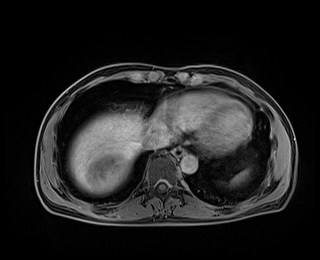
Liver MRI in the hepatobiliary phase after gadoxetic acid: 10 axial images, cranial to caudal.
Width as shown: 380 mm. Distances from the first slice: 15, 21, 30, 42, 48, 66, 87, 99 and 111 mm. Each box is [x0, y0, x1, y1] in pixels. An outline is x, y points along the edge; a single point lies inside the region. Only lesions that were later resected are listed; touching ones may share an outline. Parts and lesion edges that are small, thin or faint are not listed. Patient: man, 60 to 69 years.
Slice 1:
Cuts the liver. Focal liver lesion 1 at [85, 154, 130, 193], longest diameter 58 mm here, darker than the surrounding parenchyma.
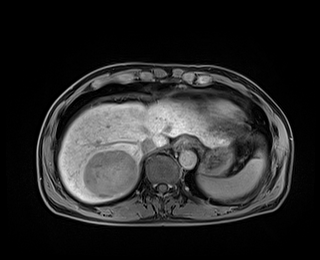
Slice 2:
Cuts the liver. Focal liver lesion 1 at [83, 150, 139, 199], 69 mm across on this slice, darker than the surrounding parenchyma.
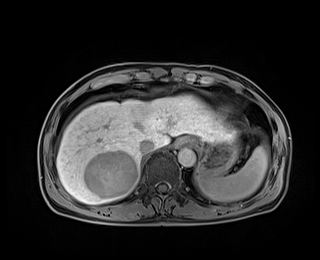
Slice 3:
Cuts the liver. Focal liver lesion 1 at [84, 150, 138, 199], longest diameter 67 mm here, hypointense to the surrounding liver.
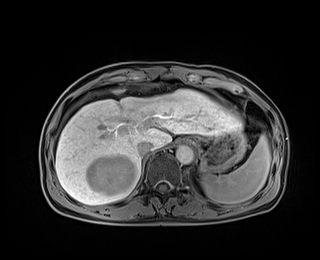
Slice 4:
Cuts the liver. Focal liver lesion 1 at [85, 154, 137, 196], longest diameter 63 mm here, hypointense to the surrounding liver.
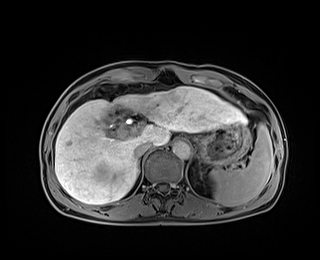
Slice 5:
Cuts the liver. Focal liver lesion 1 at [92, 159, 127, 185], longest diameter 44 mm here, hypointense relative to the liver. Focal liver lesion 2 at [164, 90, 181, 101], 20 mm across on this slice.
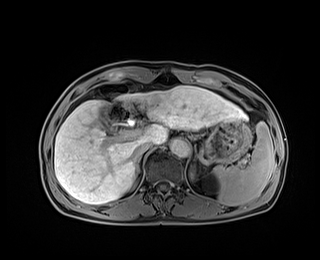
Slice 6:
Cuts the liver.
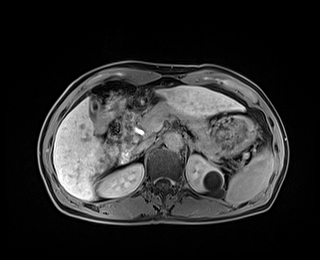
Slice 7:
Cuts the liver.
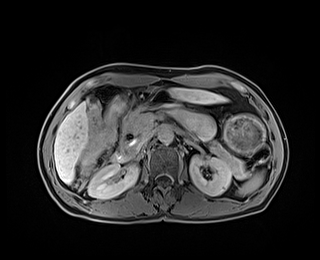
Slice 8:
Cuts the liver.
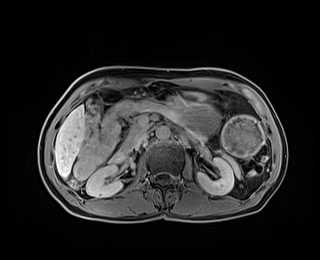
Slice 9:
Cuts the liver.
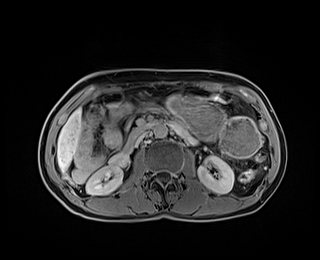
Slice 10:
Cuts the liver.
Overall: focal liver lesion 1, up to 69 mm across; focal liver lesion 2, up to 21 mm across; later resected. Histology of the resected specimen: hepatocellular carcinoma. Pathology of the surrounding liver: fibrosis or cirrhosis.